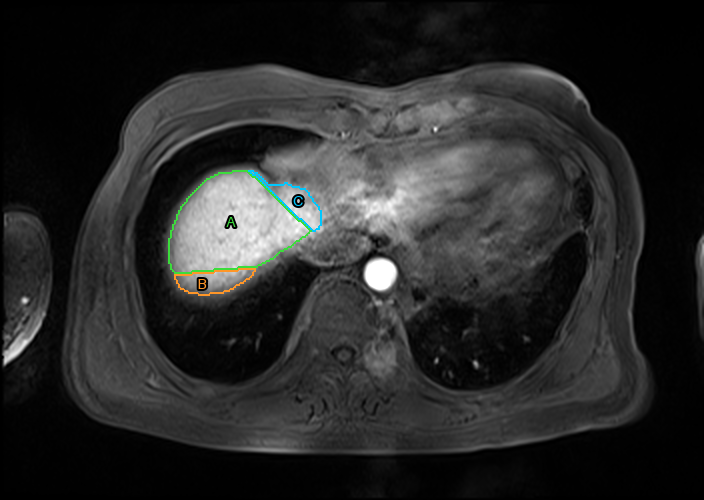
Liver MRI in the hepatobiliary phase after gadoxetic acid, axial image, with regions outlined and lettered.
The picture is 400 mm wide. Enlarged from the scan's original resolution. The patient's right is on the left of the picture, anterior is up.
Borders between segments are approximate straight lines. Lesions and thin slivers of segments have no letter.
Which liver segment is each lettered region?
A: segment VIII
B: segment VII
C: segment IV